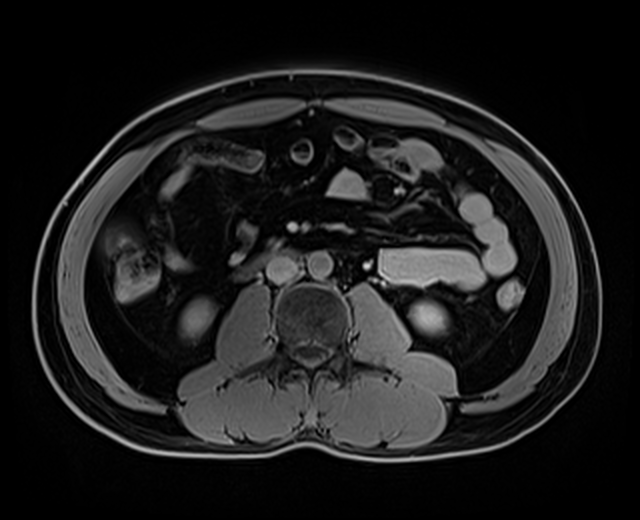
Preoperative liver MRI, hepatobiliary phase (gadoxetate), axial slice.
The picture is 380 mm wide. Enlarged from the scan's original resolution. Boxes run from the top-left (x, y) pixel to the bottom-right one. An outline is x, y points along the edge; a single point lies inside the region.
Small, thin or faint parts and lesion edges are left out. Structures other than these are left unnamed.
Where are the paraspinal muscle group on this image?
The right paraspinal muscle group is seen at (186, 380) to (303, 441). The left paraspinal muscle group lies at (318, 376) to (441, 445).